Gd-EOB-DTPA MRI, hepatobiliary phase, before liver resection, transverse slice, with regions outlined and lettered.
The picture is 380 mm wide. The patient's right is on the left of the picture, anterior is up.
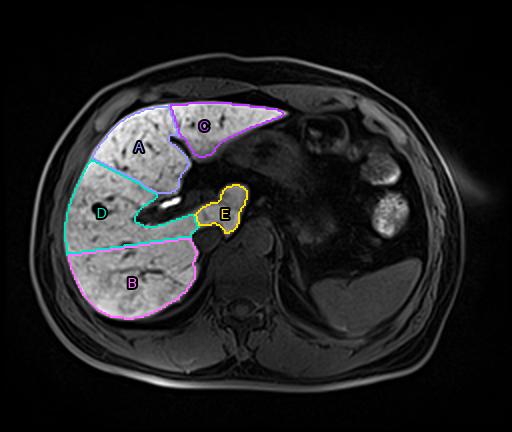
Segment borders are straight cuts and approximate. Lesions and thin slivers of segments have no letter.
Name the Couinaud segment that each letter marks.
A: segment IV (left medial section)
B: segment VI (right posterior section, inferior)
C: segment III (left lateral section, inferior)
D: segment V (right anterior section, inferior)
E: segment I (caudate lobe)